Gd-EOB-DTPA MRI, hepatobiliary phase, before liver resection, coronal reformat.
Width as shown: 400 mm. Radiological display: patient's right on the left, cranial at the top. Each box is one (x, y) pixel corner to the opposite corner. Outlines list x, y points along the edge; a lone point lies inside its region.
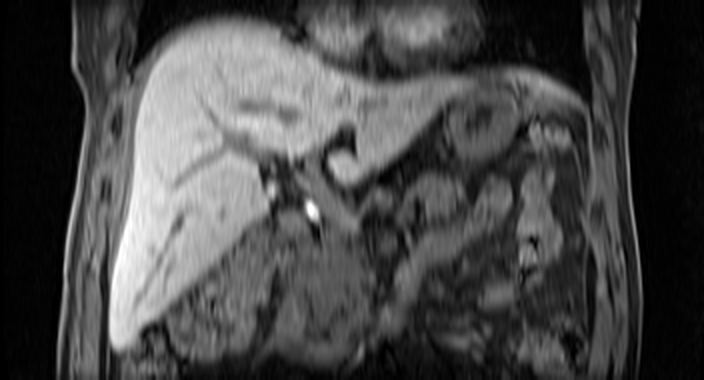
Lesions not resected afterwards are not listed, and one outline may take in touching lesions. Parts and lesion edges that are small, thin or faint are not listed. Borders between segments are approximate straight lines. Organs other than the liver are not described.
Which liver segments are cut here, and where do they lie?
S1 lies at (346, 166). S2 is seen at (394, 112). S3 lies at (371, 154). S4: (319, 102). S5 lies at (187, 208). S8: (219, 88).